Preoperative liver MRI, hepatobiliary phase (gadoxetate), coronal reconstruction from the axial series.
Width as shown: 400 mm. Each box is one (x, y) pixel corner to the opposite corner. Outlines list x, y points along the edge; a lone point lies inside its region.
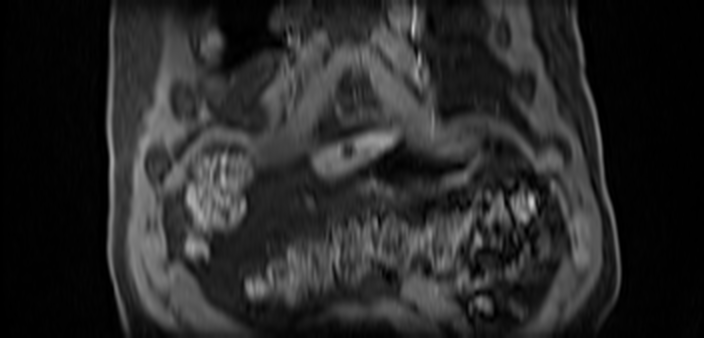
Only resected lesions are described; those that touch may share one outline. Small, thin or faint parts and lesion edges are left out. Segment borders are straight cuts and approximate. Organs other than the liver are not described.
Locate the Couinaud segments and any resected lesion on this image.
S3 lies at outline 355,137 388,137 391,146 385,147 379,157 371,157 354,173 343,173 340,179 323,179 320,173 314,172 312,159 316,157 317,148 322,148 324,143 352,143.